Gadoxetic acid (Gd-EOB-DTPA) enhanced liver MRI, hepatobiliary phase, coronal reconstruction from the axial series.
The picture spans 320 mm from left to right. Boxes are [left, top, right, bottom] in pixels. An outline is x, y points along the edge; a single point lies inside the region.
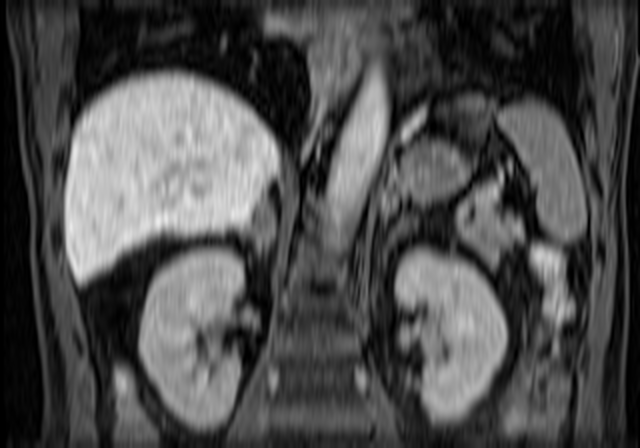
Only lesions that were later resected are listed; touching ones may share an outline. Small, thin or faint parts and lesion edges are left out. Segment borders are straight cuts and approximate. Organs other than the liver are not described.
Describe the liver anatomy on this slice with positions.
Couinaud segment VI: [62, 189, 259, 279]. Couinaud segment VII occupies [66, 70, 277, 188].